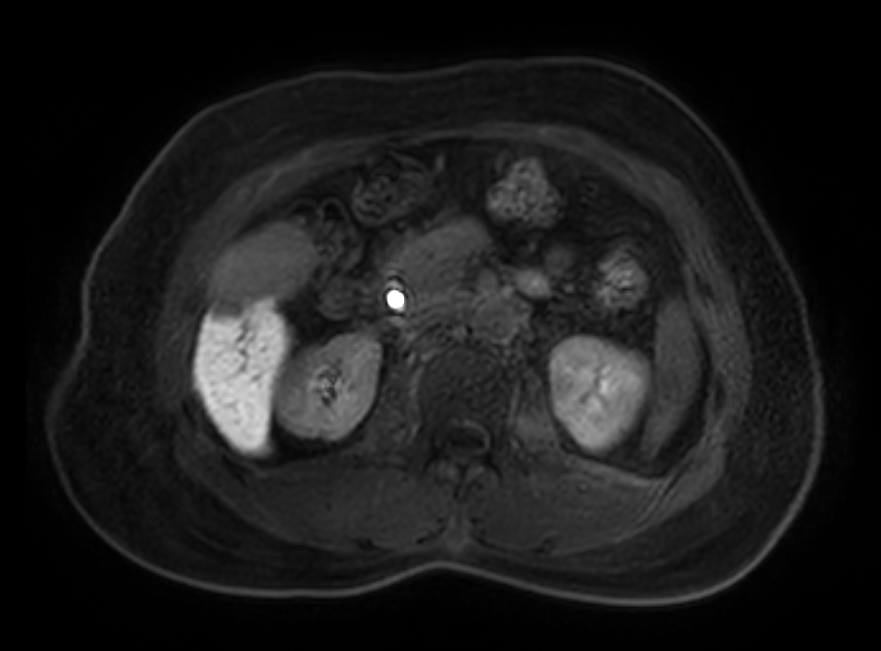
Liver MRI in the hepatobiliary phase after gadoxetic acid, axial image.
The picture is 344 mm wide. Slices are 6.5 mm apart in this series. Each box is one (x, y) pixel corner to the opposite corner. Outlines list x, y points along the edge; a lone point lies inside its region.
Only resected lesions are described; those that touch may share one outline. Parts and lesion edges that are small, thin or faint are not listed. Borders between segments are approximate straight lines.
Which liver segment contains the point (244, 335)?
Segment V (right anterior section, inferior).
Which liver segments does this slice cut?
Segments V and VI.
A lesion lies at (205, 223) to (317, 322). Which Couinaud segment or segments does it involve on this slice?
Segment V.
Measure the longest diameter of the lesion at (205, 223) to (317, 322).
About 50 mm.
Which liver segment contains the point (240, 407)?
Segment VI (right posterior section, inferior).